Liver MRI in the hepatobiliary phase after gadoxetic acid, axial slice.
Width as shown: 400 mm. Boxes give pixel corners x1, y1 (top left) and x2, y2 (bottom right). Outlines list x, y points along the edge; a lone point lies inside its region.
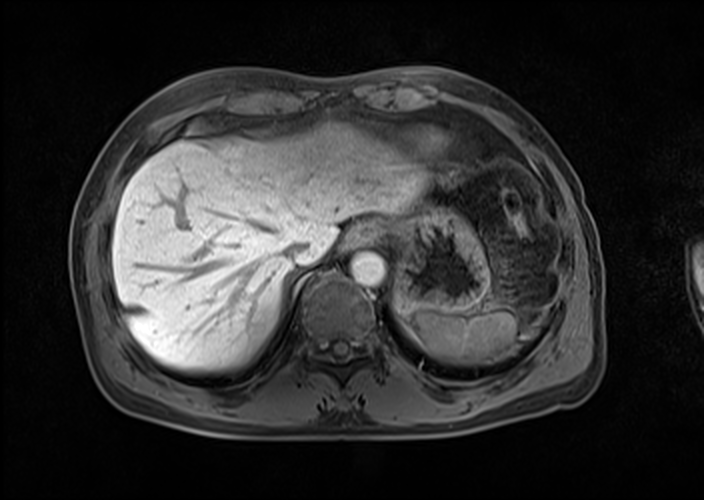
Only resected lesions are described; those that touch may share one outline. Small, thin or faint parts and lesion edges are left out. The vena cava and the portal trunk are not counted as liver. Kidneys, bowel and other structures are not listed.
{"liver": "outline 338,128 363,132 427,172 415,207 397,215 350,213 337,224 337,239 311,265 296,263 296,252 308,249 305,243 288,245 291,265 279,284 279,315 241,365 196,371 154,359 118,315 112,273 114,220 134,172 180,140 219,148 274,136 297,140", "spleen": "outline 418,314 439,314 464,322 477,320 478,316 511,314 515,329 511,339 499,347 486,349 485,353 448,355 426,345 422,334 418,333"}
This slice passes through no resected lesion.